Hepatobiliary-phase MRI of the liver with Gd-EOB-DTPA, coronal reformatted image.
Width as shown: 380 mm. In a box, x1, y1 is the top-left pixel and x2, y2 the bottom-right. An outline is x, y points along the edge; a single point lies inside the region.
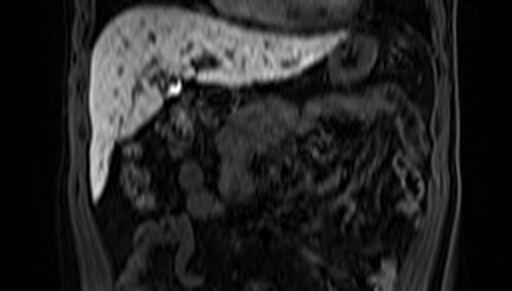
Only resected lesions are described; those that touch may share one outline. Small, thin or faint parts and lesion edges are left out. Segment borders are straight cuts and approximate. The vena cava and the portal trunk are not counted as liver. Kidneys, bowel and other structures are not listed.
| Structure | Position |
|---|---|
| liver | outline 141,4 174,4 258,32 345,35 328,52 280,80 253,80 250,84 199,80 198,73 216,67 217,56 190,60 190,76 161,68 140,72 133,87 158,97 159,103 133,132 115,138 107,154 103,184 94,196 90,180 92,53 106,25 127,8 |
This slice passes through no resected lesion.